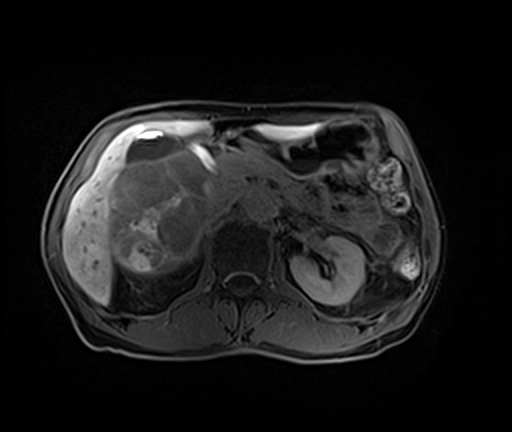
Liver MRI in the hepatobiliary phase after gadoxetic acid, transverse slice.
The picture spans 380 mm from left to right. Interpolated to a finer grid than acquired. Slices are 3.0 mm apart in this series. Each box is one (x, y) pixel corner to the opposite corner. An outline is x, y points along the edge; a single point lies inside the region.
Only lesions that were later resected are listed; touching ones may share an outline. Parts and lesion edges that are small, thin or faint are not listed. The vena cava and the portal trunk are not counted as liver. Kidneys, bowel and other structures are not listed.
Liver: (64, 120) to (213, 303) and (256, 124) to (319, 139). Right paraspinal muscle group (erector spinae): (130, 296) to (235, 347). The left paraspinal muscle group (erector spinae) is seen at (244, 300) to (357, 351). Liver lesion: (110, 152) to (213, 275), longest diameter 100 mm here, hypointense to the surrounding liver.